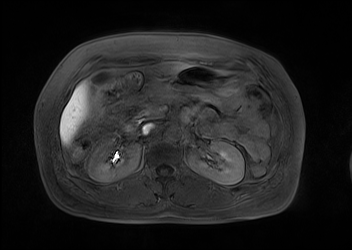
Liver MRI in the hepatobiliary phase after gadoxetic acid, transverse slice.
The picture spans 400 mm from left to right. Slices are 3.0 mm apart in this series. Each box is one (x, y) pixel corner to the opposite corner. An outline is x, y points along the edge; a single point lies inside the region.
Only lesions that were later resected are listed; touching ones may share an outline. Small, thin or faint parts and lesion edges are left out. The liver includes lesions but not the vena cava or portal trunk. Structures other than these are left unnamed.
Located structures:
- Liver: (60, 83) to (89, 143)
- Right paraspinal muscle group: (136, 192)
- Left paraspinal muscle group: (193, 193)
No lesion that was later resected is cut by this slice.